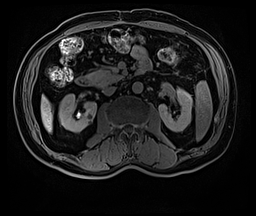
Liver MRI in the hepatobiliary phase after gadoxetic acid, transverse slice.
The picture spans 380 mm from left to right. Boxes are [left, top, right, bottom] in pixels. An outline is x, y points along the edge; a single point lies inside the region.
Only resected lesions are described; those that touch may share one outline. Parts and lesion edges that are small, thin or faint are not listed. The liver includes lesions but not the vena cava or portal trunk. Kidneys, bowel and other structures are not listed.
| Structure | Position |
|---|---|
| liver | [41, 96, 51, 131] |
| spleen | [195, 80, 211, 140] |
| right paraspinal muscle group | [78, 137, 126, 168] |
| left paraspinal muscle group | [133, 138, 176, 168] |
No lesion that was later resected is cut by this slice.